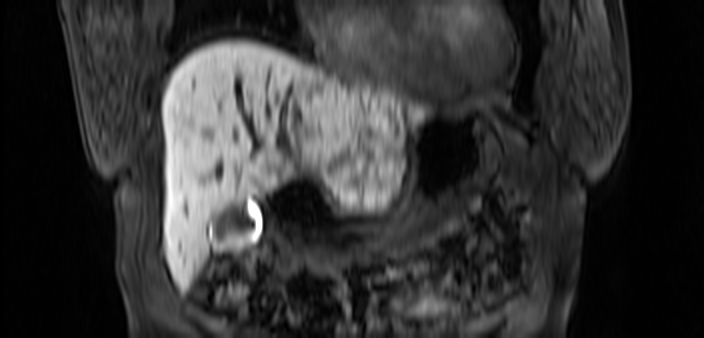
Hepatobiliary-phase MRI of the liver with Gd-EOB-DTPA, coronal reformatted image.
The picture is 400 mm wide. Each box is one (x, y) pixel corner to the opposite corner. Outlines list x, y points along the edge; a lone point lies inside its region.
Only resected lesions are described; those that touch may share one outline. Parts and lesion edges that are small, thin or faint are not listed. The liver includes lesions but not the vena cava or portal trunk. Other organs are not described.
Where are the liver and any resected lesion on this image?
The liver is seen at outline 231,37 256,37 285,48 311,69 385,85 420,100 429,114 407,133 405,178 386,210 341,210 316,173 295,173 259,194 248,189 225,194 209,212 209,257 179,295 162,252 164,85 192,48. The focal liver lesion is seen at outline 325,79 369,85 429,112 403,133 405,178 384,210 341,210 318,178 328,159 298,157 288,146 290,101 300,98 300,85, longest diameter 85 mm here.